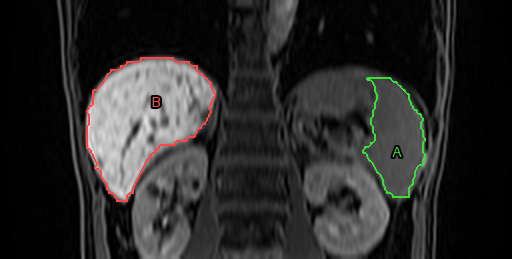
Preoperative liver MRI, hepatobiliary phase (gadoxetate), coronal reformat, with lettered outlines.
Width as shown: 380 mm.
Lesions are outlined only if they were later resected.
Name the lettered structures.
A: spleen
B: liver